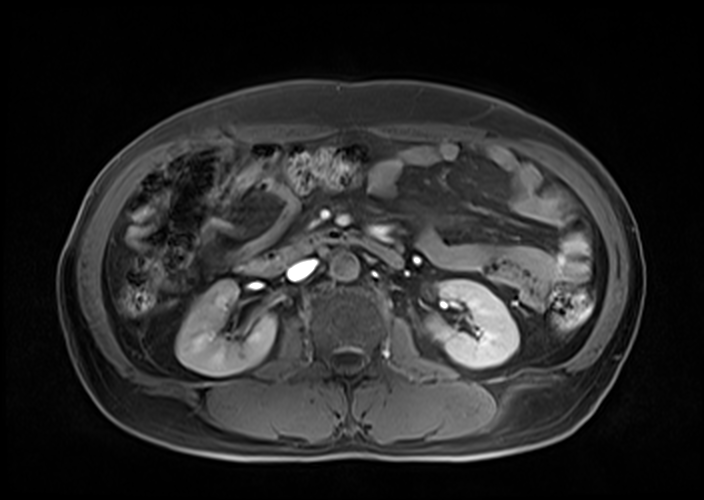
Gadoxetic acid (Gd-EOB-DTPA) enhanced liver MRI, hepatobiliary phase, axial image.
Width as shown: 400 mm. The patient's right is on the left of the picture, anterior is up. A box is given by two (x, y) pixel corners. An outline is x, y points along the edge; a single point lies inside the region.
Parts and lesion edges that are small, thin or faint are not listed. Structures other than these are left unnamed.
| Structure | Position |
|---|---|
| right paraspinal musculature | (212, 380)-(347, 441) |
| left paraspinal musculature | (356, 380)-(497, 441) |